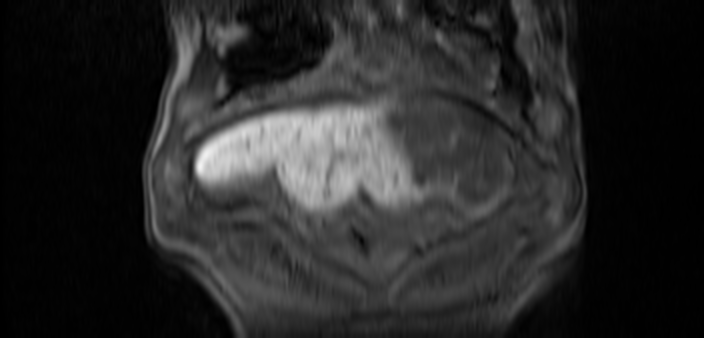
Gd-EOB-DTPA MRI, hepatobiliary phase, before liver resection, coronal reconstruction from the axial series.
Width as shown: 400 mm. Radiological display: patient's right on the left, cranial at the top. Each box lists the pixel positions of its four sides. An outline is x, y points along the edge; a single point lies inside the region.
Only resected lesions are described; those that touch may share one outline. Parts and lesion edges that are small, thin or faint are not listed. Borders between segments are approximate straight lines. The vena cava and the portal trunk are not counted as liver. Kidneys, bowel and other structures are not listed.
The liver occupies left=190, top=90, right=515, bottom=221. The liver lesion is seen at left=376, top=90, right=515, bottom=210, located in Couinaud segments II and III, measuring 91 mm on this slice, hypointense relative to the liver.